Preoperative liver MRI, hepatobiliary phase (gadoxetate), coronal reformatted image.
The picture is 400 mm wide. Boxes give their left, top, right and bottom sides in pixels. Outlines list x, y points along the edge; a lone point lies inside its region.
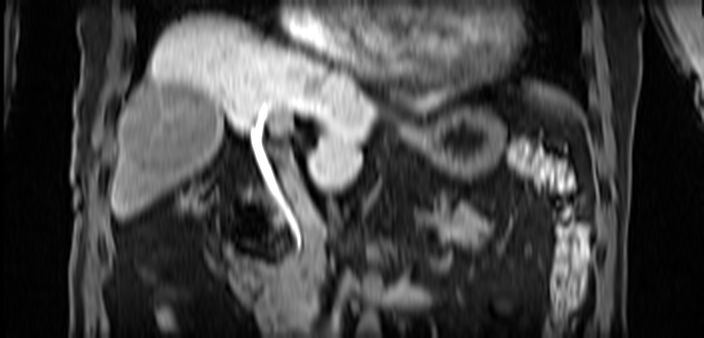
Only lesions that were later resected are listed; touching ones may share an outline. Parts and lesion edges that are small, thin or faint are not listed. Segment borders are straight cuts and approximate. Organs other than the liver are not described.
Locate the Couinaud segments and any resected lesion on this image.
Segment I is seen at outline (319, 137) (326, 137) (329, 143) (345, 143) (347, 148) (356, 147) (361, 154) (361, 167) (351, 183) (342, 189) (321, 189) (310, 178) (306, 159) (314, 151). Segment II occupies outline (325, 79) (352, 79) (371, 101) (377, 117) (373, 125) (319, 126) (316, 120) (310, 120) (312, 107) (322, 98) (320, 91). Segment III is seen at outline (317, 126) (371, 127) (371, 130) (354, 147) (347, 147) (345, 142) (329, 142) (316, 130). Segment IV is seen at outline (231, 32) (249, 32) (253, 42) (270, 42) (273, 48) (287, 48) (293, 58) (309, 59) (323, 80) (309, 120) (298, 115) (254, 120) (262, 114) (254, 105) (206, 89) (144, 88) (154, 48) (220, 42). Segment V: outline (118, 132) (221, 132) (221, 135) (215, 151) (202, 168) (187, 173) (184, 179) (174, 179) (142, 210) (135, 210) (128, 221) (117, 221) (110, 186) (116, 172). Segment VIII occupies outline (143, 89) (206, 90) (209, 95) (244, 100) (247, 106) (254, 106) (261, 114) (255, 115) (248, 126) (231, 126) (226, 116) (222, 131) (118, 131) (126, 101) and outline (183, 16) (232, 16) (235, 21) (244, 21) (249, 31) (231, 31) (220, 41) (191, 41) (188, 47) (159, 47) (166, 27). The liver lesion is seen at left=116, top=85, right=219, bottom=179, in segments V and VIII, measuring 63 mm on this slice, hypointense relative to the liver.